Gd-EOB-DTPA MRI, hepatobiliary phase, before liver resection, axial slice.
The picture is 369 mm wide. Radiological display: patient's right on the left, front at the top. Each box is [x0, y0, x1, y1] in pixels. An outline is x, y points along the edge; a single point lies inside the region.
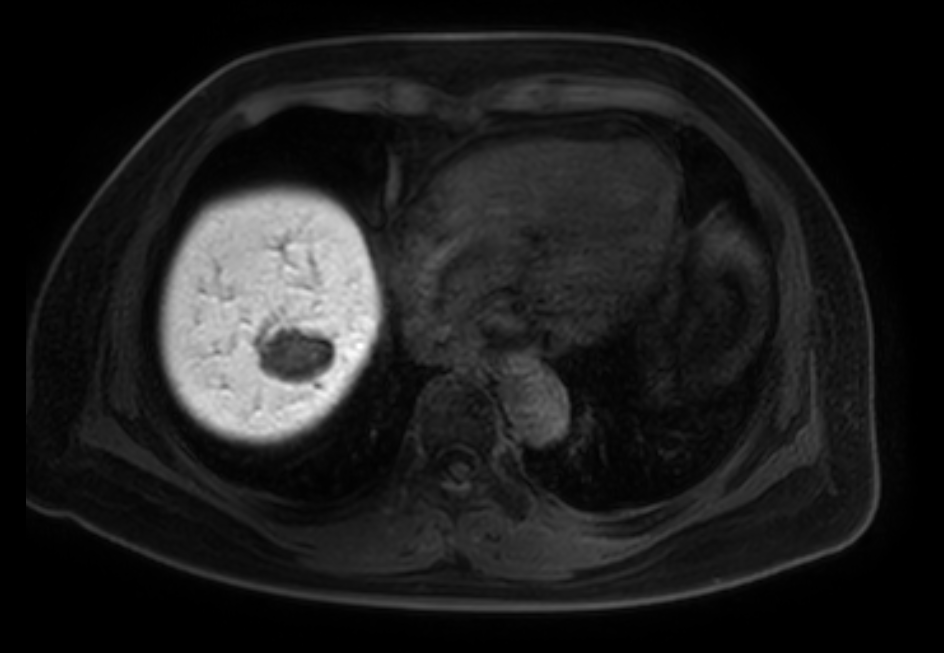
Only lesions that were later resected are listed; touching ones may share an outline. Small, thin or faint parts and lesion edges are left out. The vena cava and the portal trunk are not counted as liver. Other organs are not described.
The liver is seen at [163, 191, 376, 437]. The hepatic lesion is seen at [258, 328, 334, 383], 31 mm across on this slice, darker than the surrounding parenchyma.